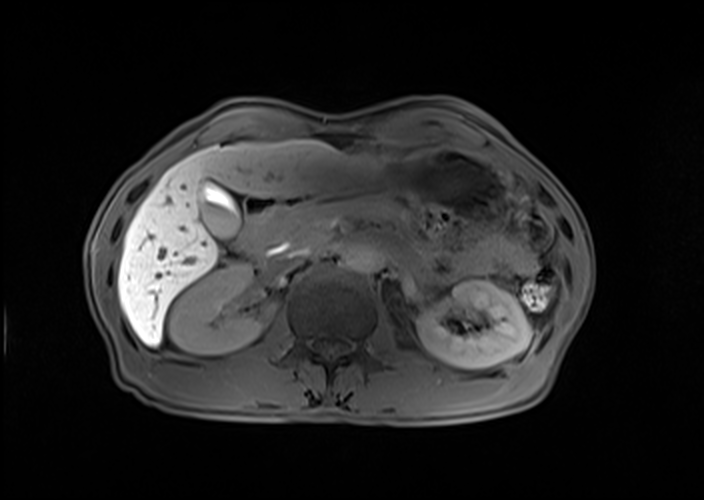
Preoperative liver MRI, hepatobiliary phase (gadoxetate), axial slice.
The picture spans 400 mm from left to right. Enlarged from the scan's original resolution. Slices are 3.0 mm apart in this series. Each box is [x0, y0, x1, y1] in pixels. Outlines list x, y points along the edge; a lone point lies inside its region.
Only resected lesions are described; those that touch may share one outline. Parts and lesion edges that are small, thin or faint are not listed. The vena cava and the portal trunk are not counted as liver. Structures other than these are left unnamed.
The liver lies at outline 288,138 323,140 338,152 375,156 385,165 343,187 293,197 256,197 202,175 195,186 197,221 217,244 217,263 169,302 161,345 146,345 132,329 118,297 124,238 138,206 170,168 198,150. The right paraspinal musculature lies at [162, 360, 323, 407]. Left paraspinal musculature: [336, 364, 501, 411].
No lesion that was later resected is cut by this slice.